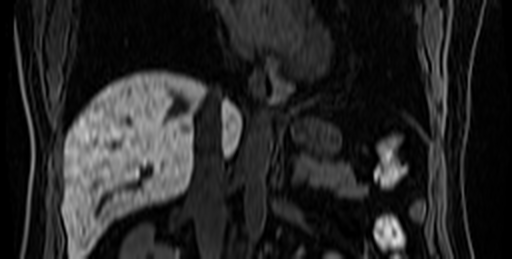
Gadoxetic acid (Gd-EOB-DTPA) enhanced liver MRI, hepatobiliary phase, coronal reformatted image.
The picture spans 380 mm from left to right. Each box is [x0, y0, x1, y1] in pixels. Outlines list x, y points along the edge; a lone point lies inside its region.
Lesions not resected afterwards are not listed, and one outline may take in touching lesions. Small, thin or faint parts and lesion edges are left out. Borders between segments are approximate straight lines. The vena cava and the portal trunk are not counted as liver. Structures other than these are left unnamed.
{"liver": "[62, 73, 203, 258] and [222, 101, 241, 157]", "spleen": "[412, 202, 425, 222]"}